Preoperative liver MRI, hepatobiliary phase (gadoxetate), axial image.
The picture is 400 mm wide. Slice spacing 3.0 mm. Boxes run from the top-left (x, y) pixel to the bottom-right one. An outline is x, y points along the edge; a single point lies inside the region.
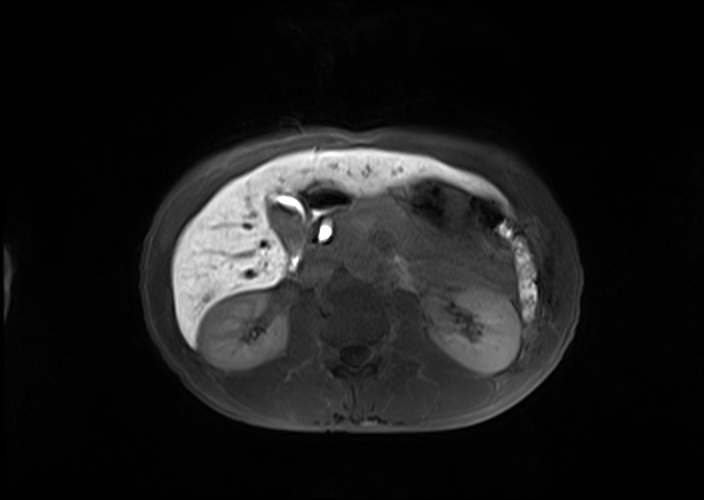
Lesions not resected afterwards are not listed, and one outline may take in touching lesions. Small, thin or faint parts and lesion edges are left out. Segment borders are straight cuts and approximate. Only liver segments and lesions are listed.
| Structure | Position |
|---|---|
| Couinaud segment III | (355, 171) |
| Couinaud segment IV | (296, 173) |
| Couinaud segment V | (235, 223) |
| Couinaud segment VI | (201, 280) |